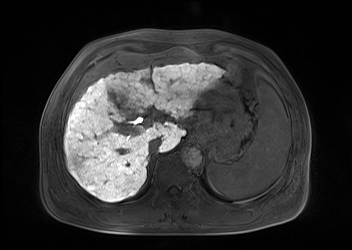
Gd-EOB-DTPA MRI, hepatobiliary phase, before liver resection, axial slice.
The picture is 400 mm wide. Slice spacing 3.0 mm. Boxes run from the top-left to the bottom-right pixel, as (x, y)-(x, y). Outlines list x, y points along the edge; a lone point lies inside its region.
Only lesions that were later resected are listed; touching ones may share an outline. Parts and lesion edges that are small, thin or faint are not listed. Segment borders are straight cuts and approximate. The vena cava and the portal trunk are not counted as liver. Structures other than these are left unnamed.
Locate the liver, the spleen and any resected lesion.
The liver lies at outline (200, 61) (227, 74) (198, 95) (189, 117) (173, 118) (154, 103) (128, 122) (146, 129) (167, 121) (186, 130) (165, 152) (159, 151) (158, 137) (148, 141) (146, 177) (138, 190) (111, 202) (82, 187) (67, 167) (63, 141) (76, 100) (100, 79) (142, 69) (150, 69) (154, 90) (154, 67). Spleen: outline (262, 84) (274, 89) (280, 98) (288, 133) (286, 156) (279, 173) (266, 186) (254, 193) (231, 196) (216, 188) (210, 177) (210, 166) (237, 164) (250, 151) (260, 127) (259, 89). The liver lesion lies at (71, 154)-(83, 168), lying in Couinaud segment VII, longest diameter 18 mm here, darker than the surrounding parenchyma.